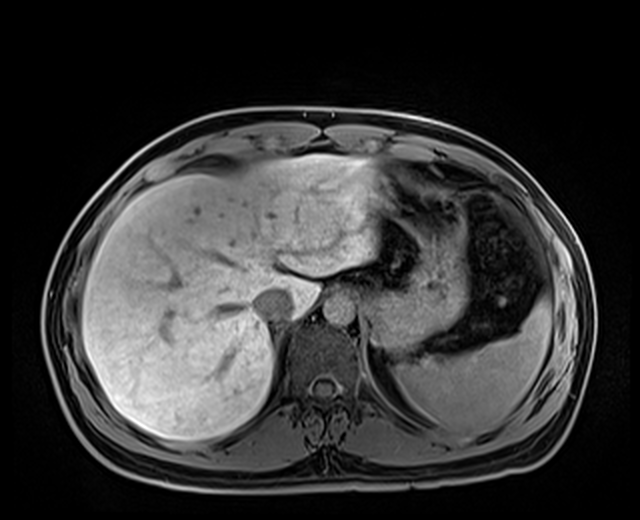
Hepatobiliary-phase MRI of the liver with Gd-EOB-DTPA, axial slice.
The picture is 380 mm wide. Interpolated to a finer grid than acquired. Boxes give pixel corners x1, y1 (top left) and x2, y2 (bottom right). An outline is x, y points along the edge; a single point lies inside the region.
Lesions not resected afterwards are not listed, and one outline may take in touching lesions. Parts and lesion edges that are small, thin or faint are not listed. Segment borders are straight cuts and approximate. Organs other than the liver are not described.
{"segment I (caudate lobe)": "outline 276,272 291,272 315,280 319,284 317,299 305,313 295,319 292,319 294,306 290,294 283,289 268,287 268,278", "segment II (left lateral section, superior)": "outline 308,154 365,160 381,176 381,199 369,212 375,234 373,255 357,265 321,277 304,277 282,265 280,232 264,167 264,162", "segment IV (left medial section)": "outline 254,164 263,164 267,174 281,248 281,267 267,281 136,199 148,188 178,176 225,176", "segment VII (right posterior section, superior)": "outline 246,306 253,306 253,311 267,328 271,379 261,405 251,417 229,431 209,437 162,437 122,415 106,395 84,345 84,336 92,334", "segment VIII (right anterior section, superior)": "outline 134,200 139,200 224,258 265,280 267,289 255,296 253,305 84,335 84,294 94,258 112,224"}